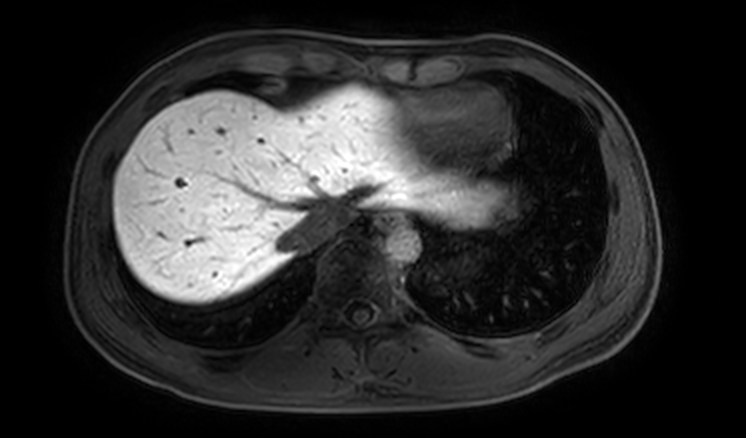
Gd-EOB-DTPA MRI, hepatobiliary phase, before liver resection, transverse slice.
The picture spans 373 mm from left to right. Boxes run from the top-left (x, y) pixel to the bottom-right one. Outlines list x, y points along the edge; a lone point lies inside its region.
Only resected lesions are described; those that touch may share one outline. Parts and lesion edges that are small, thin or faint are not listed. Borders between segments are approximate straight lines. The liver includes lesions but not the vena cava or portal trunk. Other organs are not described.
Liver: (114, 82) to (509, 303).
No lesion that was later resected is cut by this slice.